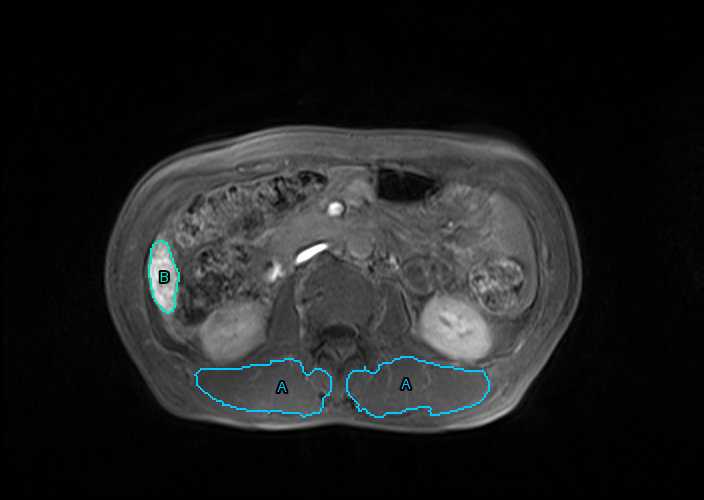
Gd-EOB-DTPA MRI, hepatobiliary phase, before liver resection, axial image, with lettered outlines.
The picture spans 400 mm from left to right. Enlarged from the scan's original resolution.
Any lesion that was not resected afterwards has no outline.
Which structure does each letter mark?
A: paraspinal muscle group (erector spinae)
B: liver